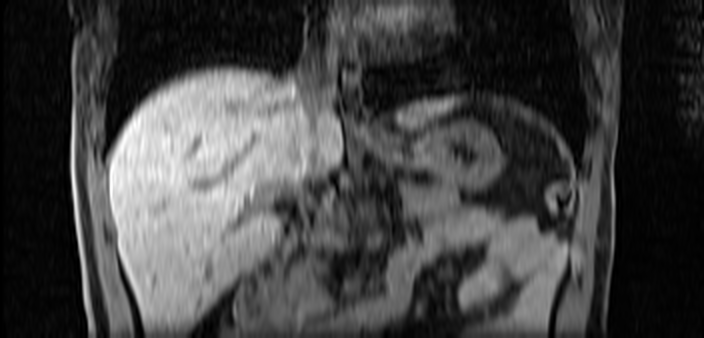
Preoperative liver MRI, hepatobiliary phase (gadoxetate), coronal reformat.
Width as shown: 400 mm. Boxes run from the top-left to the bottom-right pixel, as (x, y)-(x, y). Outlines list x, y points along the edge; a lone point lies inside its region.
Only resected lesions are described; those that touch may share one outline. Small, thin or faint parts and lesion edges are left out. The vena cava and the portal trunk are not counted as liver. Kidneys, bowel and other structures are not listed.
{"liver": "(110, 69)-(343, 337) and (398, 96)-(455, 126)"}
No resected lesion lies on this slice.